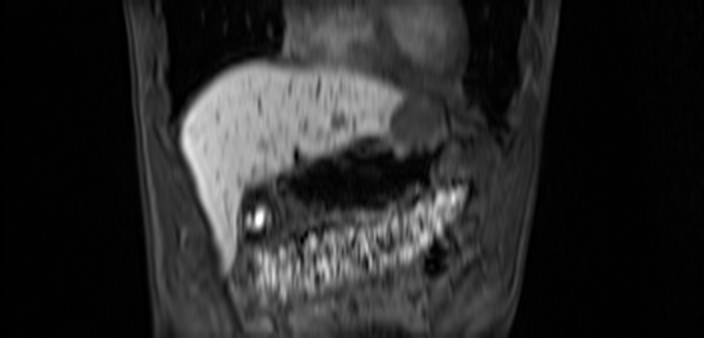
Preoperative liver MRI, hepatobiliary phase (gadoxetate), coronal reconstruction from the axial series.
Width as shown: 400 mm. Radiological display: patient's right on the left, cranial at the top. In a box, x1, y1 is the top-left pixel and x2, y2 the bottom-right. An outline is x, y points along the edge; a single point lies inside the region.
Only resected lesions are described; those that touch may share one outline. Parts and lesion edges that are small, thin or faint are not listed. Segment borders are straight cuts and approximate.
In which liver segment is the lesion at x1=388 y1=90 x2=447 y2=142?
Segments II and III.
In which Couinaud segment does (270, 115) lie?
Segment IV (left medial section).
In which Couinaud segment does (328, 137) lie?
Segment III (left lateral section, inferior).
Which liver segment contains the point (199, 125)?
Segment VIII (right anterior section, superior).
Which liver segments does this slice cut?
Segments II, III, IV and VIII.
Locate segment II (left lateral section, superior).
Outline 348,69 366,69 373,79 384,79 387,85 395,85 397,90 424,90 447,107 445,120 320,120 327,106 344,98.
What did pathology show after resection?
Hepatocellular carcinoma.